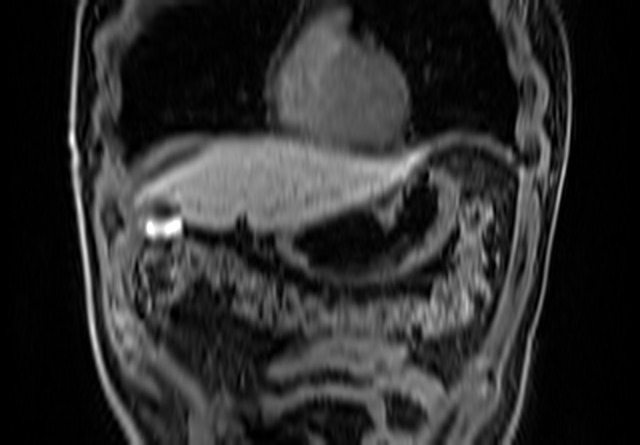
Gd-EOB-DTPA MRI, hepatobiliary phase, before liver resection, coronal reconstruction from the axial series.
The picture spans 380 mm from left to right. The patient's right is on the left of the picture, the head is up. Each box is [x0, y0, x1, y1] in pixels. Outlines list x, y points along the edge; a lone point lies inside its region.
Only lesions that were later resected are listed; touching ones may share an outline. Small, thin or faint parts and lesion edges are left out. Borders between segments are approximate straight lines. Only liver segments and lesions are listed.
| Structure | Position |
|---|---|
| segment II (left lateral section, superior) | (311, 169) |
| segment III (left lateral section, inferior) | (279, 209) |
| segment IV (left medial section) | (227, 181) |